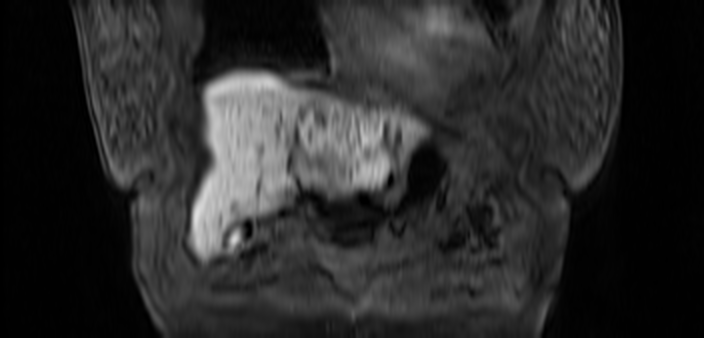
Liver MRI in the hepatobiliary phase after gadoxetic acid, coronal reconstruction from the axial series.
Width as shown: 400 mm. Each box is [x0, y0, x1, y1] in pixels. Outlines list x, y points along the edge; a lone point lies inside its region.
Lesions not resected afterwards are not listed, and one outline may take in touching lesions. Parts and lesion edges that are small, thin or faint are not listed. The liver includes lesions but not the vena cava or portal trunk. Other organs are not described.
The liver lies at outline 233,69 270,69 299,90 328,90 365,111 410,111 425,135 387,175 386,189 336,194 303,184 295,173 297,188 281,191 274,216 227,221 219,252 199,258 190,246 194,196 202,194 202,175 216,167 212,143 202,135 204,91. Lesion: outline 329,95 343,106 362,106 355,116 407,117 375,122 383,128 393,159 386,189 357,189 364,180 342,172 342,157 300,157 306,149 300,146 298,133 304,128 298,122 311,121, longest diameter 64 mm here.